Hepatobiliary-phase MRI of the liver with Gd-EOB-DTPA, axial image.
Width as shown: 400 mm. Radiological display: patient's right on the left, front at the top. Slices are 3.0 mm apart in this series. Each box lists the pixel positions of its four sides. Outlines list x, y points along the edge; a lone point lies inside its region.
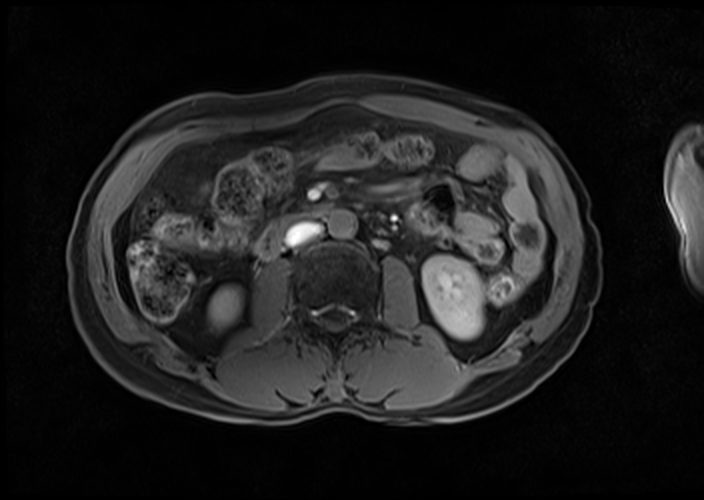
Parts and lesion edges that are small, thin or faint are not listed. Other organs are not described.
The right paraspinal musculature occupies left=214, top=344, right=323, bottom=405. Left paraspinal musculature: left=342, top=342, right=455, bottom=407.